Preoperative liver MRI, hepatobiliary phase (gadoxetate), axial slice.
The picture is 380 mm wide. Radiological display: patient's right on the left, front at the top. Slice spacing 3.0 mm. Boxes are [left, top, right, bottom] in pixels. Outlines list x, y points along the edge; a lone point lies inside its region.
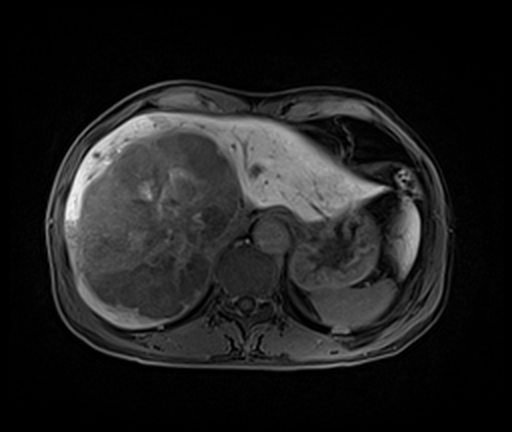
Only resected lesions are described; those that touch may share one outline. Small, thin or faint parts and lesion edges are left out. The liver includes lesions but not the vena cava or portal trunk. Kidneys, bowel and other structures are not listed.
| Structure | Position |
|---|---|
| liver | [66, 112, 393, 325] and [396, 196, 419, 279] |
| spleen | [312, 280, 393, 323] |
| liver lesion | [78, 130, 241, 321]; longest diameter 147 mm here; hypointense relative to the liver |